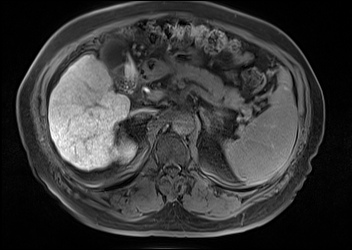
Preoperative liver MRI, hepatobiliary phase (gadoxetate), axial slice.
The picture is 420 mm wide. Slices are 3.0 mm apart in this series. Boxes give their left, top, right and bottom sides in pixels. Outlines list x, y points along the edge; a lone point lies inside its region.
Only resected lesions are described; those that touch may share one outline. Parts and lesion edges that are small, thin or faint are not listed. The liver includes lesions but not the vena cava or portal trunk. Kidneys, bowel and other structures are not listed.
Located structures:
- Liver: outline (85, 55) (92, 55) (106, 68) (112, 83) (110, 88) (117, 94) (121, 93) (127, 96) (129, 100) (129, 107) (126, 117) (114, 123) (114, 138) (108, 152) (110, 162) (102, 168) (94, 168) (90, 170) (82, 170) (62, 158) (62, 155) (51, 137) (48, 120) (49, 99) (52, 90) (60, 81) (61, 77) (67, 72) (67, 69) (76, 60)
- Spleen: outline (281, 70) (287, 72) (291, 79) (293, 106) (296, 112) (296, 126) (291, 145) (286, 156) (267, 176) (254, 181) (242, 180) (227, 159) (227, 143) (237, 141) (247, 126) (271, 106) (271, 95) (278, 87)
No resected lesion lies on this slice.